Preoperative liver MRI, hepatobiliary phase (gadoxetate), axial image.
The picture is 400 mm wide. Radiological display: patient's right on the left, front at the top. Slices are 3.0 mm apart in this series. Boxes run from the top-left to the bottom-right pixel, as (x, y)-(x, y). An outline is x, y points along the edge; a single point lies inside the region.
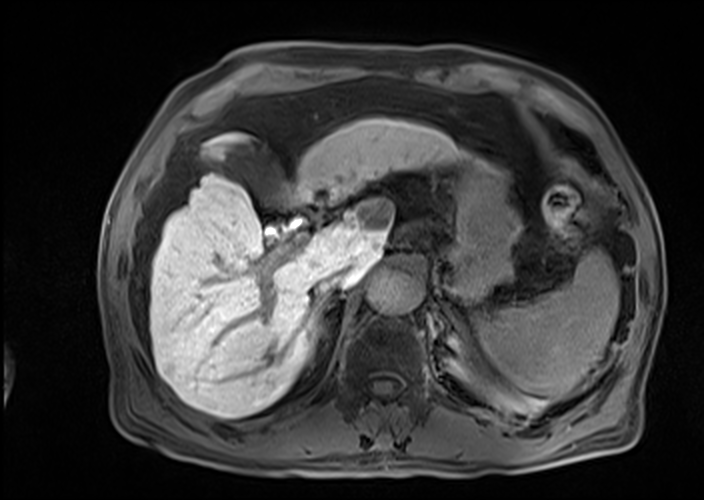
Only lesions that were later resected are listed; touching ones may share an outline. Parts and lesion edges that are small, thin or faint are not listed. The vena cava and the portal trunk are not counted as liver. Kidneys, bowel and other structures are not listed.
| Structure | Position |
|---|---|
| liver | box (150, 176)-(395, 417) and outline (374, 118) (435, 130) (453, 142) (459, 157) (443, 163) (390, 169) (379, 177) (366, 179) (343, 201) (331, 205) (324, 203) (318, 207) (309, 201) (298, 201) (294, 197) (296, 182) (302, 175) (300, 168) (310, 150) (330, 134) |
| spleen | (476, 252)-(617, 393) |
| lesion | (356, 198)-(395, 231); 25 mm across on this slice; hypointense relative to the liver |